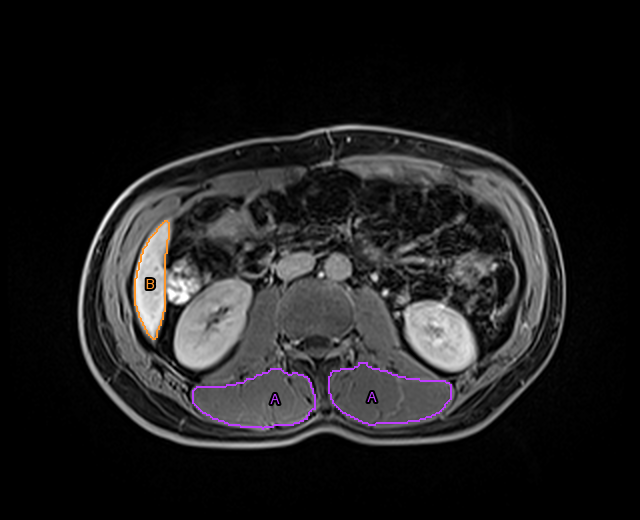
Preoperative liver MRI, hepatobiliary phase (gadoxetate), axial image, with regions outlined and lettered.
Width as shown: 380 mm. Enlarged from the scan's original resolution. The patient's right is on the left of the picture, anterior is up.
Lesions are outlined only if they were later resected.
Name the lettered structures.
A: paraspinal muscle group (erector spinae)
B: liver